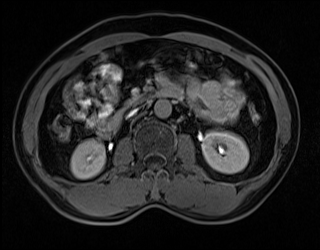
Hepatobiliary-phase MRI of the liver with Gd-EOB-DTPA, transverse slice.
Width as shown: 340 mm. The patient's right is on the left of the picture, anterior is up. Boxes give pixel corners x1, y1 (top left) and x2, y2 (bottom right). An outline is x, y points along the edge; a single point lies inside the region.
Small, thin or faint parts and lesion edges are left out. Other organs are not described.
On this slice:
- Right back muscle group (paraspinal): x1=70 y1=179 x2=153 y2=214
- Left back muscle group (paraspinal): x1=159 y1=174 x2=236 y2=214